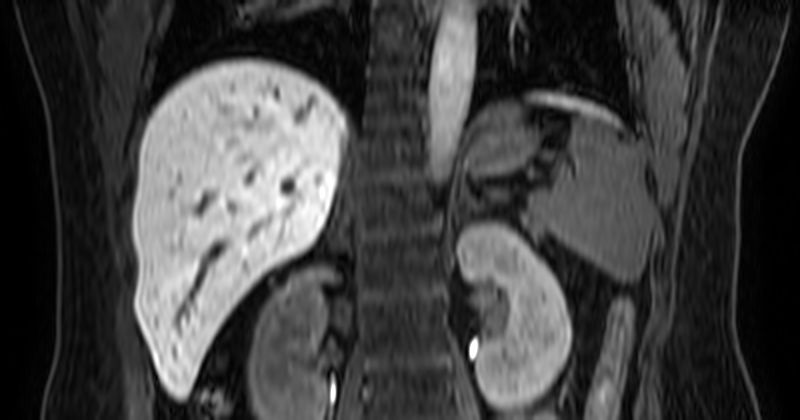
Gadoxetic acid (Gd-EOB-DTPA) enhanced liver MRI, hepatobiliary phase, coronal reformat.
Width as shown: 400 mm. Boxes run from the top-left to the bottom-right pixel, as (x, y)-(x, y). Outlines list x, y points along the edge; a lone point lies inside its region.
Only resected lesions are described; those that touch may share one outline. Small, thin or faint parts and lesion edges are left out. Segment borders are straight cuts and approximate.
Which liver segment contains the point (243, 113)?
Segment VII (right posterior section, superior).
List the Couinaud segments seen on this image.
Segments II, VI, VII and VIII.
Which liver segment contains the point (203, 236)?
Segment VI (right posterior section, inferior).
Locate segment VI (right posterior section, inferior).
Outline (140, 168) (337, 168) (327, 214) (315, 238) (296, 255) (289, 255) (263, 271) (229, 309) (211, 337) (186, 395) (173, 395) (162, 382) (136, 314) (134, 301) (140, 265) (134, 238) (134, 205).